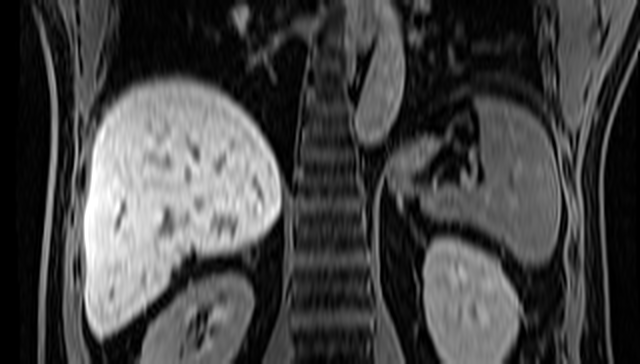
Liver MRI in the hepatobiliary phase after gadoxetic acid, coronal reformatted image.
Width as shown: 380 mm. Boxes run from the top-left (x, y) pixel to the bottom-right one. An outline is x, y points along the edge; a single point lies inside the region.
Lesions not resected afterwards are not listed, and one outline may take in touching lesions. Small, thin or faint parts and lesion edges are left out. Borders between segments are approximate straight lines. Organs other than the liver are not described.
Couinaud segment V is seen at outline 87,207 147,207 145,231 135,249 133,271 125,279 121,291 115,294 115,307 105,324 108,338 97,338 90,332 92,324 86,312 88,259 84,223. Couinaud segment VI occupies outline 148,207 279,210 258,242 247,242 234,252 215,252 212,257 185,252 163,291 157,292 141,312 135,312 128,323 107,333 116,294 134,271. Couinaud segment VII is seen at outline 166,76 202,81 205,86 212,86 215,91 228,96 245,112 269,147 277,168 279,206 148,206 152,200 148,170 150,158 174,99. Couinaud segment VIII is seen at outline 163,76 173,92 173,99 149,158 147,170 151,200 147,206 88,206 94,147 108,112 133,86 140,86 143,81 160,81.
This slice passes through no resected lesion.